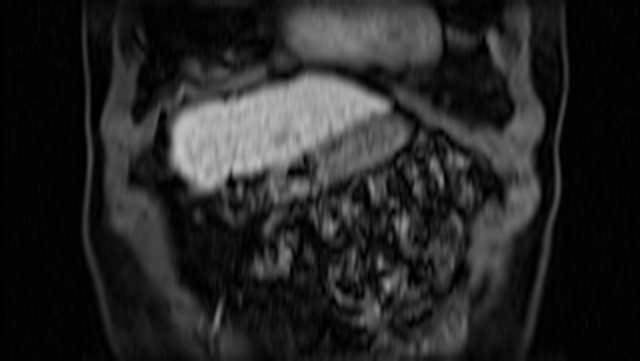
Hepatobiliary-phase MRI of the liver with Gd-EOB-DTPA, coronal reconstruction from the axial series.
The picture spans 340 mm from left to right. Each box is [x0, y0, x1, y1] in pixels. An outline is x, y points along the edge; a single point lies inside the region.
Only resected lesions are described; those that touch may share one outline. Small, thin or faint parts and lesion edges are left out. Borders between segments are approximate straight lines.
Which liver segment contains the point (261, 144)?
Segment III.
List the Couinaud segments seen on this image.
Segments II, III and IV.